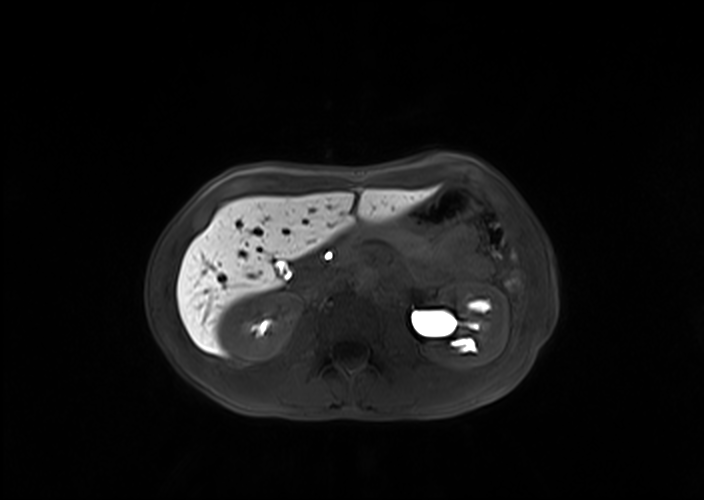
Gd-EOB-DTPA MRI, hepatobiliary phase, before liver resection, axial image.
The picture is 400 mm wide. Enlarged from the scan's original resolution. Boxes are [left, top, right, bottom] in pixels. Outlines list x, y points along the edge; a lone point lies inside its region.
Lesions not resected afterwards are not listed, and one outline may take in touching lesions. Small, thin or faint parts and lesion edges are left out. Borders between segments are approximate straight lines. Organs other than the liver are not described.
Segment III lies at [356, 182, 441, 225]. Segment IV: outline 336,190 347,190 355,196 351,225 339,237 315,251 290,259 262,198 307,198. Segment V is seen at outline 242,196 259,196 263,200 289,256 289,259 273,262 273,271 279,281 182,265 186,248 210,225 214,214. Segment VI is seen at outline 182,266 277,282 271,289 258,289 234,299 221,312 215,337 227,350 225,357 200,349 186,331 176,305 176,284.
No lesion that was later resected is cut by this slice.